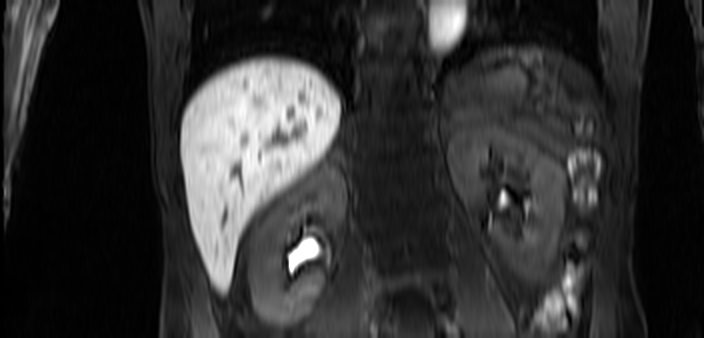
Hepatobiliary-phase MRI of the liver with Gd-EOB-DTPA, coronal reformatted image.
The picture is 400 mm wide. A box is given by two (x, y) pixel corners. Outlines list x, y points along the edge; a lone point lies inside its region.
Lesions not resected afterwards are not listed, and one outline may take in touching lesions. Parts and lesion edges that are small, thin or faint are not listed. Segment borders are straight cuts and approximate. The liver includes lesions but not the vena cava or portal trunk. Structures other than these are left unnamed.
The liver is seen at outline (247, 58) (294, 58) (297, 63) (308, 63) (335, 91) (339, 120) (321, 157) (257, 205) (243, 223) (237, 233) (231, 278) (223, 295) (216, 289) (212, 276) (206, 273) (194, 230) (194, 217) (190, 215) (180, 151) (182, 122) (190, 101) (202, 85) (215, 74) (230, 69) (233, 63) (244, 63). Spleen: outline (547, 58) (576, 58) (589, 77) (585, 80) (585, 83) (579, 83) (575, 89) (572, 83) (566, 83) (566, 80) (552, 62) (546, 61).
No lesion that was later resected is cut by this slice.